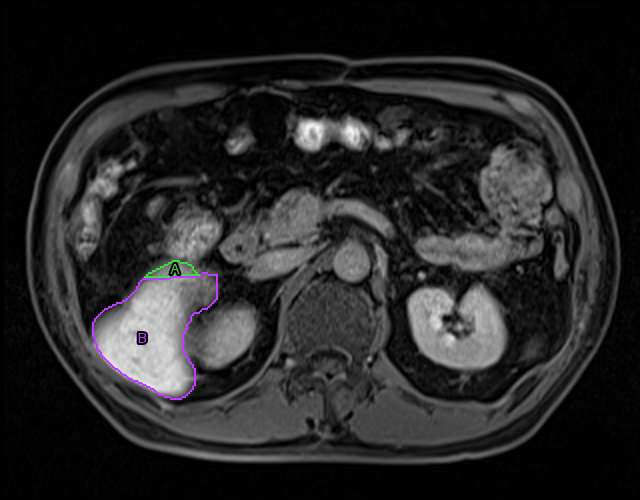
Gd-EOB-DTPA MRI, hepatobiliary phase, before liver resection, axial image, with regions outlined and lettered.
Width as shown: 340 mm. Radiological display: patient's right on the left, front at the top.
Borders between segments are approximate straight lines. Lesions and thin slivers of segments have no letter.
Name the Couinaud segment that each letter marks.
A: Couinaud segment V
B: Couinaud segment VI